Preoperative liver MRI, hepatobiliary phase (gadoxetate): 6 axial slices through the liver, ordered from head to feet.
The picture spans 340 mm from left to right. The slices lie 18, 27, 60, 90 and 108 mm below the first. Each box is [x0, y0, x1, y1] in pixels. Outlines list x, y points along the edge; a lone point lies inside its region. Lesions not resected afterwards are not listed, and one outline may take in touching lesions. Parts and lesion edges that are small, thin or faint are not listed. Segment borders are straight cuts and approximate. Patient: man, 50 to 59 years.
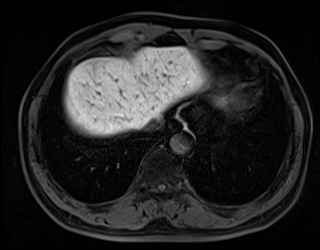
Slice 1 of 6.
Seen here: S2, S4 and S8.
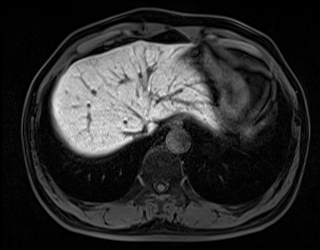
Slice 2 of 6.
Seen here: S2, S4, S7 and S8.
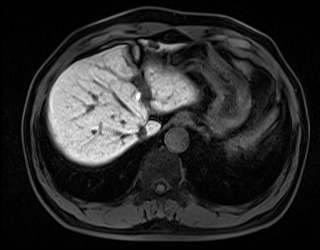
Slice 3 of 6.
Seen here: S1, S3, S4, S7 and S8. Focal liver lesion at [147, 41, 159, 49], lying in S3, 15 mm across on this slice.
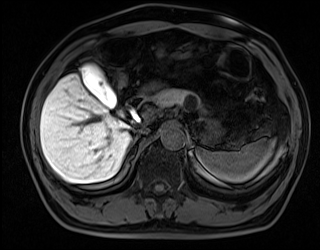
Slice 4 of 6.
Seen here: S5 and S6.
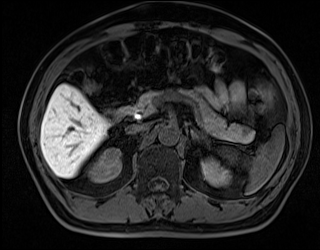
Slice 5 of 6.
Seen here: S5 and S6.
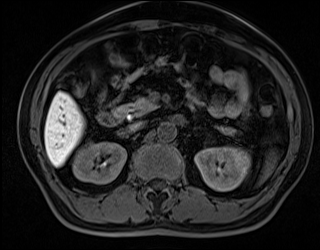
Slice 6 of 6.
Seen here: S5 and S6.
Overall: focal liver lesion in S2 and S3, up to 17 mm across; later resected. Histology of the resected specimen: hepatocellular carcinoma. Pathology of the surrounding liver: fibrosis or cirrhosis.